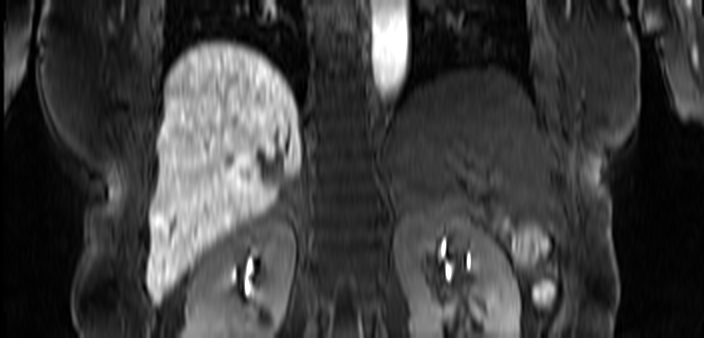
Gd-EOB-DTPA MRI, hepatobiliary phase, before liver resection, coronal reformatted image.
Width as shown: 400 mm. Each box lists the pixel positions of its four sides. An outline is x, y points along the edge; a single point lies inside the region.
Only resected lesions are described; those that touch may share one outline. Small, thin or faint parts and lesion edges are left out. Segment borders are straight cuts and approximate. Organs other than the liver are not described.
S6 lies at outline (159, 163) (300, 163) (301, 167) (296, 179) (281, 180) (276, 205) (262, 216) (241, 221) (226, 237) (207, 247) (196, 263) (187, 265) (161, 304) (153, 305) (144, 270) (152, 241) (148, 230) (150, 196) (156, 188). S7 is seen at left=160, top=37, right=301, bottom=163. S8 is seen at outline (163, 121) (178, 121) (181, 127) (191, 128) (191, 135) (186, 142) (181, 143) (181, 146) (187, 149) (186, 152) (173, 152) (171, 157) (158, 157) (156, 133).